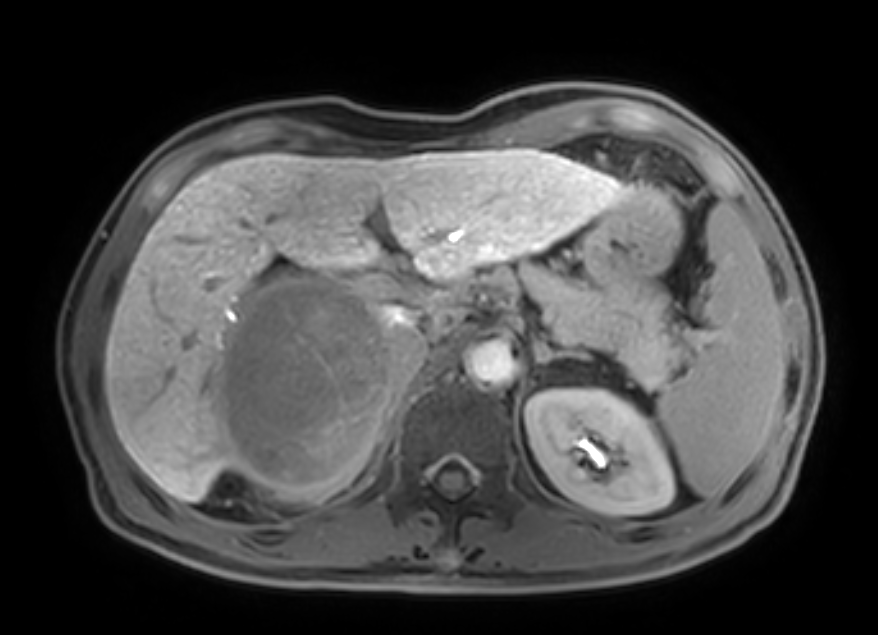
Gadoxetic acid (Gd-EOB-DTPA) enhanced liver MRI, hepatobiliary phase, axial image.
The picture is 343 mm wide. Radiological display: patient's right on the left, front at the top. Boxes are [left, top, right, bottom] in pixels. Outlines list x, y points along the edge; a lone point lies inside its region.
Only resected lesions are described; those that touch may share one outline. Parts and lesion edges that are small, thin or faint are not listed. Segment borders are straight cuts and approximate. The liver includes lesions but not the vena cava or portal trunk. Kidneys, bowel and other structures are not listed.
Anatomy and findings:
- Liver: [104, 148, 619, 504]
- Spleen: outline 722,205 738,214 769,279 781,371 754,453 738,465 718,494 706,496 681,468 678,446 662,418 662,403 697,368 716,333 712,321 716,264 708,255 708,218
- Right paraspinal muscle group (erector spinae): [282, 498, 443, 562]
- Left paraspinal muscle group (erector spinae): (538, 540)
- Focal liver lesion: [218, 283, 394, 491]; in S6, extending into S5; 82 mm across on this slice